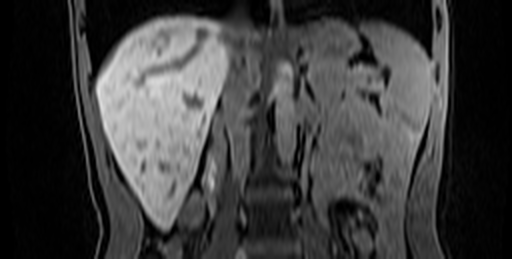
Preoperative liver MRI, hepatobiliary phase (gadoxetate), coronal reformat.
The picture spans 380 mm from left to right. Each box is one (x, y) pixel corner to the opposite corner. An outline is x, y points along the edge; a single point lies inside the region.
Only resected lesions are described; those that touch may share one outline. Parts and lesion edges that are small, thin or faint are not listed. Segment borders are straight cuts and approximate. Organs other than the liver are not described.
S6: outline 98,97 183,97 185,104 190,105 192,109 202,108 204,102 200,97 215,97 195,172 175,211 175,217 166,230 156,225 144,209 140,195 130,184 104,128. S7: outline 157,16 196,16 198,20 208,20 210,24 217,25 225,53 225,71 215,96 98,96 98,82 118,45 129,32 133,32 141,24 147,24 149,20 155,20.